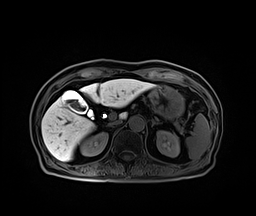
Gd-EOB-DTPA MRI, hepatobiliary phase, before liver resection, axial slice.
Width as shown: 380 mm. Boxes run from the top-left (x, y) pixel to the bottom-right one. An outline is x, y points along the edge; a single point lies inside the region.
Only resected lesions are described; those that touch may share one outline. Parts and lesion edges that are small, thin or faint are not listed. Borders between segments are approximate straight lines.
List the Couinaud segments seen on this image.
Segments I, III, IV, V and VI.
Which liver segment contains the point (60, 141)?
Segment VI.
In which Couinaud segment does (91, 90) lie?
Segment IV.